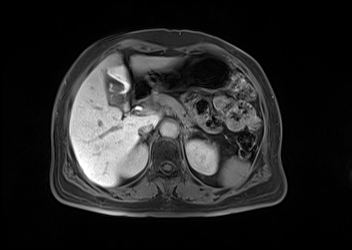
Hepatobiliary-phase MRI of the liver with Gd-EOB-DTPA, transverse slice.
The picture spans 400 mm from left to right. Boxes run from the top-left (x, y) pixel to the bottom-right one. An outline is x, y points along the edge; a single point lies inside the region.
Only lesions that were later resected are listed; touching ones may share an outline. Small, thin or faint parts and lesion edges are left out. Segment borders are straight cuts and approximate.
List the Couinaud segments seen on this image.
Couinaud segments I, III, IV, V and VI.
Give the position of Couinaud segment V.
Outline 90,73 98,77 102,82 106,91 108,105 115,107 121,112 120,119 123,120 128,115 137,116 140,127 70,129 71,108 74,98 85,78.
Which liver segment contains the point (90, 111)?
Couinaud segment V.
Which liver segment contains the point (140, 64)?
Couinaud segment III.
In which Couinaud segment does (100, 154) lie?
Couinaud segment VI.
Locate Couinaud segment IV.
Outline 116,52 120,55 120,61 116,64 111,65 104,71 102,81 98,76 92,73 92,71 105,58.